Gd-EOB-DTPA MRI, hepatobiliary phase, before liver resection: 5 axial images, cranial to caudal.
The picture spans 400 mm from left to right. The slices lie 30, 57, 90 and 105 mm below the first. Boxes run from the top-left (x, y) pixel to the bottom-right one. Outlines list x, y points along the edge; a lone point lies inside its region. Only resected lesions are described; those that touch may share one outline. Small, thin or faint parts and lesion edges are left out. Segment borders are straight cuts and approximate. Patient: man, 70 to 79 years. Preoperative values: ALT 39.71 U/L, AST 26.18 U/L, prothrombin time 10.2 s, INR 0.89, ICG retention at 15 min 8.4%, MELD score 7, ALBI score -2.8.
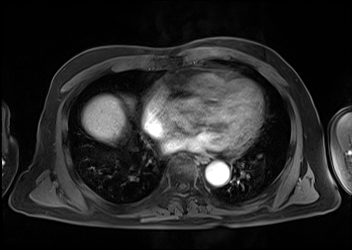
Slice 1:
Shows segments 4 and 8.
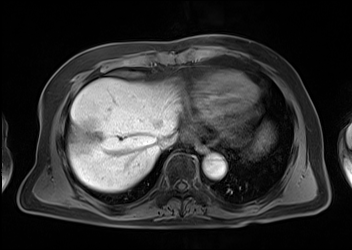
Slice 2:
Shows segments 2, 4, 7 and 8.
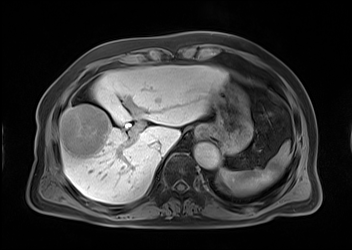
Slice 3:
Shows segments 1, 3, 4, 7 and 8. Lesion at (58, 107) to (107, 159), lying in segment 8, measuring 63 mm on this slice, darker than the surrounding parenchyma.
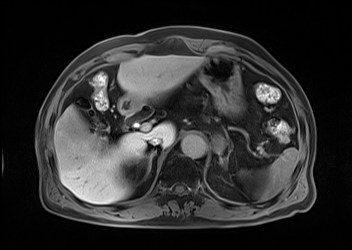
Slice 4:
Shows segments 1, 3, 5 and 6.
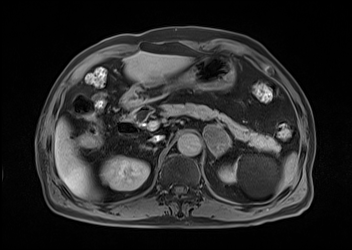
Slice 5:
Shows segments 3, 5 and 6.
Summary: lesion in segments 5 and 8, up to 63 mm across; later resected. Pathology after resection: hepatocellular carcinoma.
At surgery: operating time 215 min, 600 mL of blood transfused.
No post-hepatectomy liver failure of grade B or C was recorded.